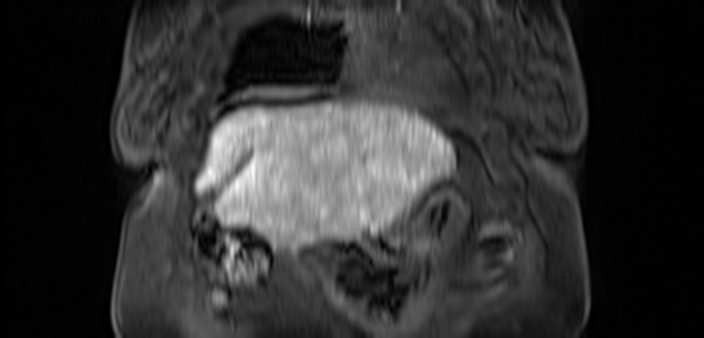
Hepatobiliary-phase MRI of the liver with Gd-EOB-DTPA, coronal reformatted image.
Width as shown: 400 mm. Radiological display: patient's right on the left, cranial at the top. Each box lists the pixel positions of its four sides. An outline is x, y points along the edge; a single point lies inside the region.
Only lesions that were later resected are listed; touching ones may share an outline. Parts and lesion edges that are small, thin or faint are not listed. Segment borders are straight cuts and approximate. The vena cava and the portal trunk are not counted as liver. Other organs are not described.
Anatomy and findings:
- Liver: outline (245, 100) (255, 106) (314, 106) (317, 100) (392, 100) (395, 106) (416, 106) (449, 138) (457, 172) (427, 189) (423, 204) (410, 216) (381, 226) (378, 237) (360, 242) (323, 237) (280, 252) (252, 226) (221, 226) (214, 215) (214, 189) (204, 200) (194, 194) (214, 122) (240, 111)